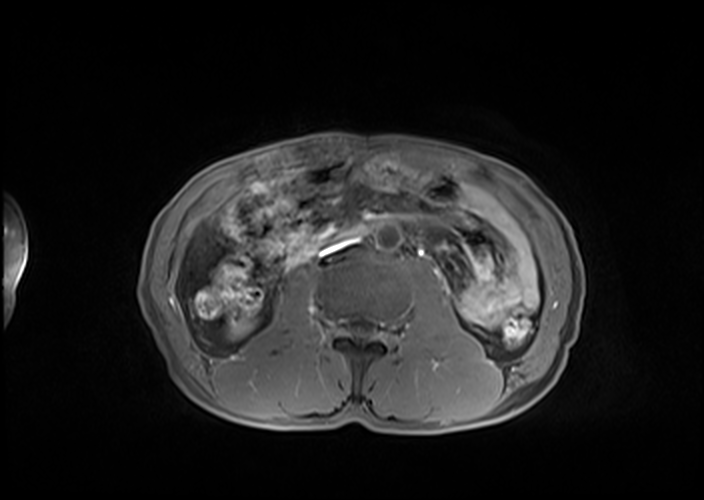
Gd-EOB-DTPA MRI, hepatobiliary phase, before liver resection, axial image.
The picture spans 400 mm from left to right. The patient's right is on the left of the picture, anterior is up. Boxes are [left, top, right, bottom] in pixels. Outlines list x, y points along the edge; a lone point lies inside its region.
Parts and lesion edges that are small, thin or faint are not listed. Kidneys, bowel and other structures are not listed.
Right back muscle group (paraspinal): outline 298,344 323,344 347,368 347,389 339,405 331,411 262,417 230,405 218,391 216,376 224,362 259,360. Left back muscle group (paraspinal): outline 410,342 420,352 442,362 473,360 491,366 499,378 499,391 493,405 483,411 437,419 380,415 368,395 366,376 374,364 387,362 400,351 402,344 405,346.